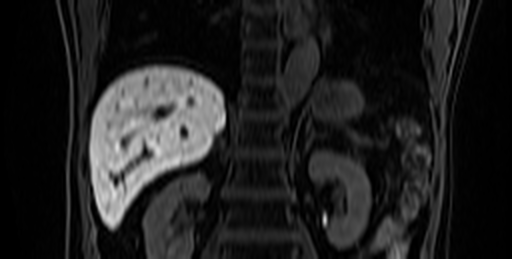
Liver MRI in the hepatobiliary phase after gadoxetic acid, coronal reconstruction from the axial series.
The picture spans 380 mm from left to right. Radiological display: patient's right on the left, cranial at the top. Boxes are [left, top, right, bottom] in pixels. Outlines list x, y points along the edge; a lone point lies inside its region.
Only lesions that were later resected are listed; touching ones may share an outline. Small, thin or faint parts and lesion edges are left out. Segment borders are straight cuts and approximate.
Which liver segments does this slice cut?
Segments VI and VII.
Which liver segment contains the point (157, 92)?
Segment VII.
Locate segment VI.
[90, 121, 223, 226].